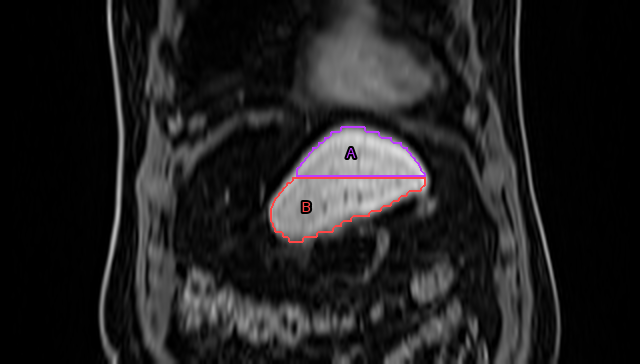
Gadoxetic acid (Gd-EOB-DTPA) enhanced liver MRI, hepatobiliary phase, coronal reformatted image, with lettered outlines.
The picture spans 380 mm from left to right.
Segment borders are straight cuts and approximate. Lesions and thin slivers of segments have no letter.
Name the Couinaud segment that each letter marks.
A: segment 2
B: segment 3